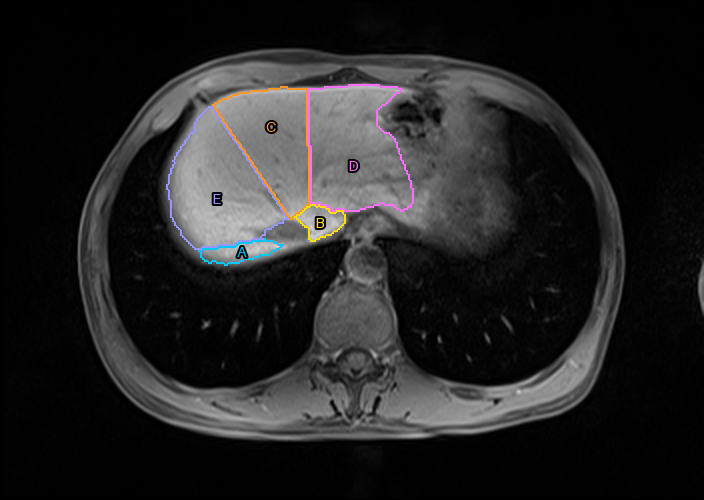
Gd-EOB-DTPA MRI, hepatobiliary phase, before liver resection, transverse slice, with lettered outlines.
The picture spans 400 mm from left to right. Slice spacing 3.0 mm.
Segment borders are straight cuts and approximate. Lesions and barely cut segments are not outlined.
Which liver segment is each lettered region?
A: segment VII
B: segment I
C: segment IV
D: segment II
E: segment VIII